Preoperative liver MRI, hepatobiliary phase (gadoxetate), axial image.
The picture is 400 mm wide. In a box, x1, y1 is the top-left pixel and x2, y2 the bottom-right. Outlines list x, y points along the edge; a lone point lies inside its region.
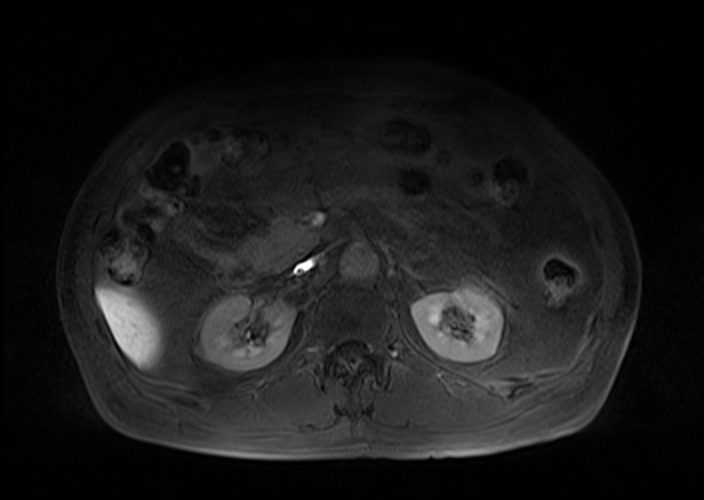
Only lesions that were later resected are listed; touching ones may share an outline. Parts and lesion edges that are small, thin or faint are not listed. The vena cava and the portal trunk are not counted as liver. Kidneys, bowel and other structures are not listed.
Located structures:
- Liver: x1=96 y1=284 x2=163 y2=367
- Right paraspinal muscle group: x1=206 y1=372 x2=343 y2=435
- Left paraspinal muscle group: x1=358 y1=370 x2=505 y2=431
This slice passes through no resected lesion.